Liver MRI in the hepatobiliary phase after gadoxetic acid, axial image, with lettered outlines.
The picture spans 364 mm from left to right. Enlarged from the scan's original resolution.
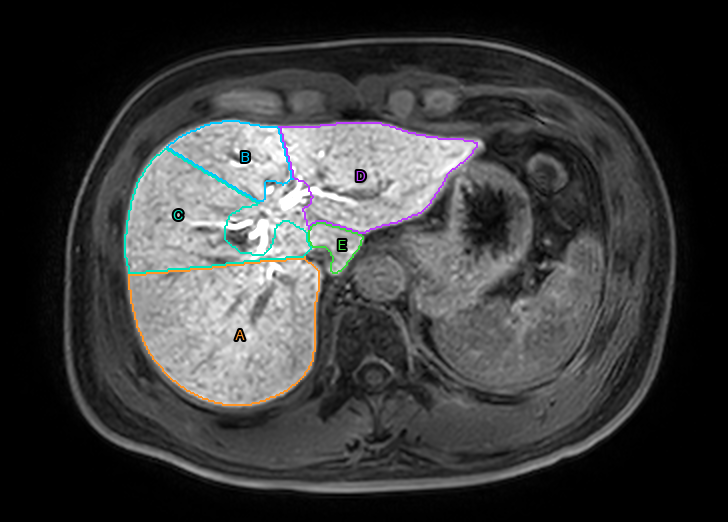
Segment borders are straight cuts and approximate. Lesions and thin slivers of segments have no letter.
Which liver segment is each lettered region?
A: S7
B: S4
C: S8
D: S2
E: S1